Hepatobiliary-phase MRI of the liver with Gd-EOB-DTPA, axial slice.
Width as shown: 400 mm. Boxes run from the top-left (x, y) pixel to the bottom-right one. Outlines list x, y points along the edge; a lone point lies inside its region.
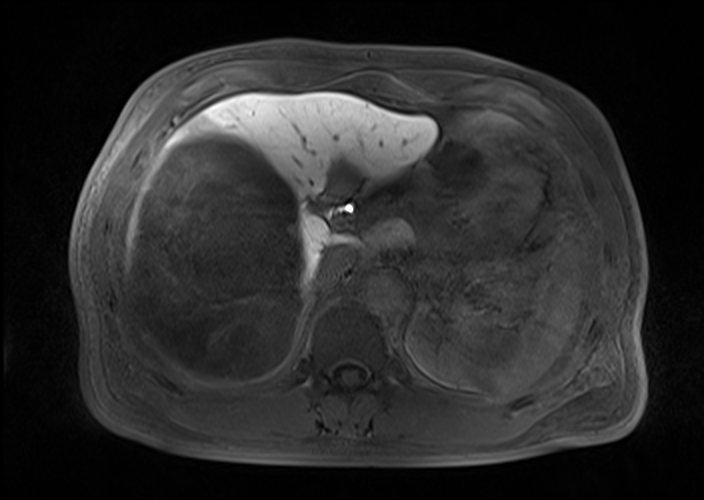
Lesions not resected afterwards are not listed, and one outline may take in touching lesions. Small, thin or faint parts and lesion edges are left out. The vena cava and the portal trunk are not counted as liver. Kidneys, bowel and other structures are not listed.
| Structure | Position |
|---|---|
| liver | box (120, 92) to (437, 387) and point (393, 230) and point (472, 123) |
| spleen | outline 564,270 577,274 579,301 559,353 535,379 513,387 498,385 494,370 510,361 520,334 538,323 540,310 562,281 |
| focal liver lesion | (128, 128) to (311, 385); longest diameter 149 mm here; darker than the surrounding parenchyma |